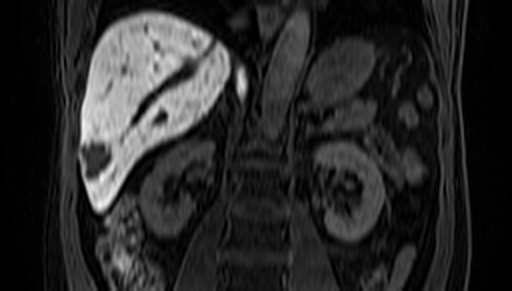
Liver MRI in the hepatobiliary phase after gadoxetic acid, coronal reformat.
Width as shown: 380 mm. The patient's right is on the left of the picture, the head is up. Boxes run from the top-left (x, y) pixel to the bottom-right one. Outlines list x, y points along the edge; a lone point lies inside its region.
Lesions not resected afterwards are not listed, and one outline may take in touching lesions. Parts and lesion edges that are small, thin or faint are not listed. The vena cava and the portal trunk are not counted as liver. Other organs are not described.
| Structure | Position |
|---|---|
| liver | (78, 12) to (227, 209) |
| liver lesion | (80, 137) to (113, 181); 35 mm across on this slice; hypointense to the surrounding liver |